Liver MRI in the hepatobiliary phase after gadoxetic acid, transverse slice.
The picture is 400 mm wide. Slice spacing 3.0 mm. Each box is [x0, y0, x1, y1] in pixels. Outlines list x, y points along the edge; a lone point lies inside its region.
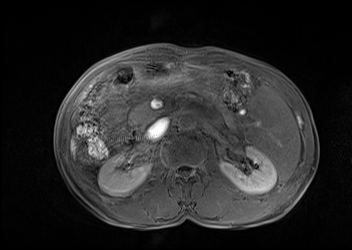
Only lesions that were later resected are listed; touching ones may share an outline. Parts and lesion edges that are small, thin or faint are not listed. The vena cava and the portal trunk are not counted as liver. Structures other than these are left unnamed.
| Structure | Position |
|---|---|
| spleen | [248, 88, 299, 183] |
| right paraspinal musculature | [105, 186, 180, 221] |
| left paraspinal musculature | [191, 182, 259, 220] |